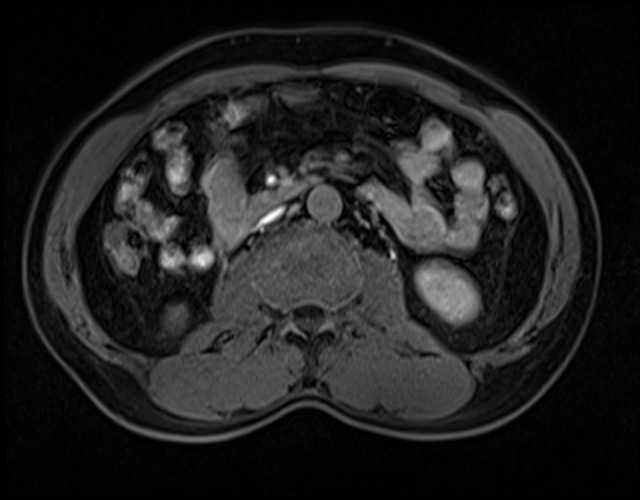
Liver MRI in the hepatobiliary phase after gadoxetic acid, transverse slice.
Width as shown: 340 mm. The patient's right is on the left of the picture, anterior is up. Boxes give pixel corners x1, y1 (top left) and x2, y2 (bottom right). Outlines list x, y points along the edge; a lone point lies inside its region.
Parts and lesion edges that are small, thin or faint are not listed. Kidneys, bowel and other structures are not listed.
The right paraspinal musculature is seen at x1=150 y1=336 x2=305 y2=419. Left paraspinal musculature: x1=320 y1=336 x2=473 y2=417.